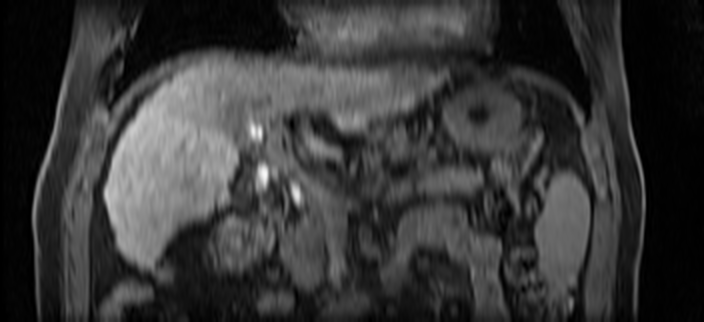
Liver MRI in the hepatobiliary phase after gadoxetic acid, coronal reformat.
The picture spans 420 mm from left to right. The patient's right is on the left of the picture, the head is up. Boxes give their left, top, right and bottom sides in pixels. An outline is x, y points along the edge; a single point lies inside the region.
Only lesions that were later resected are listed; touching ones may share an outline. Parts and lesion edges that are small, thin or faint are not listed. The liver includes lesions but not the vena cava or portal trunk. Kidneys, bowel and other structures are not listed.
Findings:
- Liver: outline (201, 55) (226, 55) (238, 65) (338, 65) (354, 75) (408, 65) (444, 70) (449, 79) (408, 105) (383, 110) (364, 130) (339, 130) (320, 110) (293, 110) (272, 125) (231, 130) (239, 164) (229, 177) (229, 204) (216, 201) (207, 215) (177, 220) (163, 255) (152, 266) (137, 266) (118, 250) (110, 230) (104, 194) (110, 157) (146, 96) and outline (303, 136) (318, 136) (327, 146) (340, 146) (341, 154) (339, 159) (335, 160) (332, 155) (311, 155) (308, 150) (303, 150)
- Spleen: outline (555, 176) (574, 176) (577, 184) (583, 187) (587, 207) (583, 250) (579, 252) (575, 270) (569, 273) (566, 281) (553, 281) (548, 275) (542, 265) (536, 235)
This slice passes through no resected lesion.